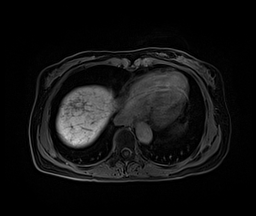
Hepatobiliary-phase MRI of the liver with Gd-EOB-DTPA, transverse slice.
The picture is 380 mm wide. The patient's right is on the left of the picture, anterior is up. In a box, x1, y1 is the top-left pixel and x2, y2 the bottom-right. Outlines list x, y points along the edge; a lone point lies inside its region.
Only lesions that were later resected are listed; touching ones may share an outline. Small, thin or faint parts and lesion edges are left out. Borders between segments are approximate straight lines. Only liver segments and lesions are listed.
S4 lies at (97, 96). S7 is seen at (80, 136). S8: (74, 114).
This slice passes through no resected lesion.